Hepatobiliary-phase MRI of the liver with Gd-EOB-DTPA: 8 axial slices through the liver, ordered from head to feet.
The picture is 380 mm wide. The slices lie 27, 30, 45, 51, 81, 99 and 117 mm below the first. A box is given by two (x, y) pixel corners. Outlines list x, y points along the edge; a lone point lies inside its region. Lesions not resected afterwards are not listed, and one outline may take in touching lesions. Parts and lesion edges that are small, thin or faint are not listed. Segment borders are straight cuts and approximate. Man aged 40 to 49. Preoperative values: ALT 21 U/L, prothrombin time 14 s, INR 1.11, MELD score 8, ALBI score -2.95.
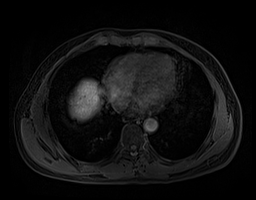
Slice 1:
Seen here: Couinaud segments IV and VIII.
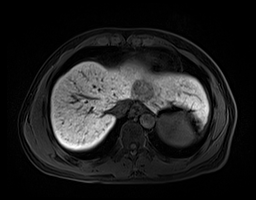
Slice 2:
Seen here: Couinaud segments II, IV, VII and VIII. Focal liver lesion at (131, 79)-(153, 101), located in Couinaud segment II, longest diameter 36 mm here, darker than the surrounding parenchyma.
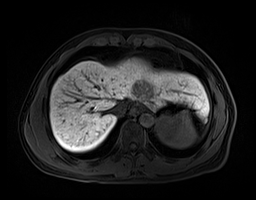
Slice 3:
Seen here: Couinaud segments II, IV, VII and VIII. Focal liver lesion at (131, 80)-(154, 98), lying in Couinaud segment II, 38 mm across on this slice, hypointense to the surrounding liver.
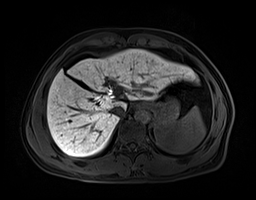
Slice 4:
Seen here: Couinaud segments I, II, IV, VII and VIII.
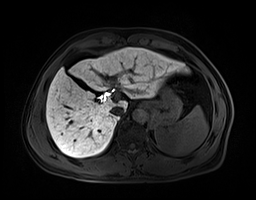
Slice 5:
Seen here: Couinaud segments I, III, IV, VII and VIII.
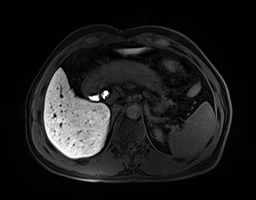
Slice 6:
Seen here: Couinaud segments III, V and VI.
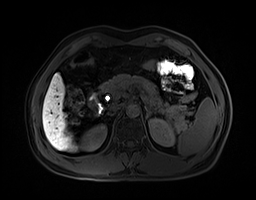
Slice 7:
Seen here: Couinaud segments V and VI.
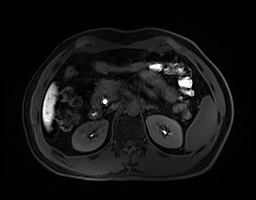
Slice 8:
Seen here: the liver.
Overall: focal liver lesion in Couinaud segment II, up to 38 mm across; later resected. Histology of the resected specimen: hepatocellular carcinoma. Non-tumoral liver on pathology: fibrosis or cirrhosis.
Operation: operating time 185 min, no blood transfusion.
No post-hepatectomy liver failure of grade B or C was recorded.